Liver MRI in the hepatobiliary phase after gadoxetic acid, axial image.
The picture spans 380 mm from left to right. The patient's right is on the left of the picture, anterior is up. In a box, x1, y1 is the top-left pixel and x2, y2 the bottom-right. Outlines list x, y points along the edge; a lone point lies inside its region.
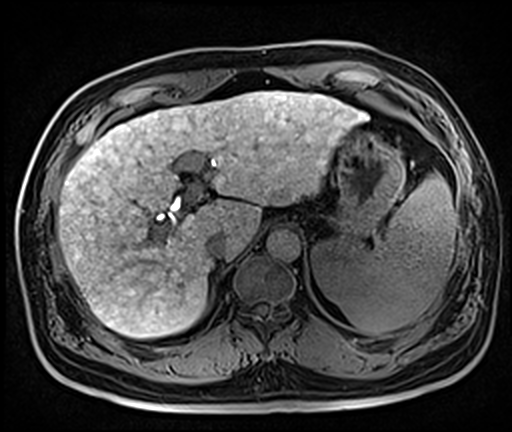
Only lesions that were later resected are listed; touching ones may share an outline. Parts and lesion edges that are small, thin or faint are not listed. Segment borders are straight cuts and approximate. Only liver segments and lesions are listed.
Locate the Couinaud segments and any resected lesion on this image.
S1 lies at outline 220,198 249,202 259,206 261,210 255,233 233,257 226,255 226,236 221,231 206,235 204,230 190,219 202,206. S3 lies at x1=174 y1=92 x2=365 y2=205. S4: outline 170,108 173,108 185,151 174,157 169,164 169,169 177,178 177,187 167,201 158,203 78,163 78,160 112,128 150,112. S5 occupies outline 76,164 161,204 155,209 147,210 145,241 150,246 165,246 189,218 207,236 203,247 70,269 60,241 60,206 66,178. S6: outline 198,248 203,248 211,260 203,309 187,327 163,335 136,337 106,325 94,313 72,273 72,270 82,268 153,258.